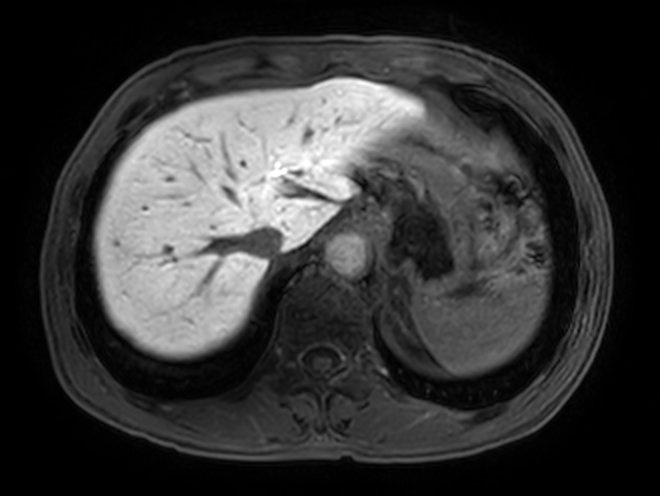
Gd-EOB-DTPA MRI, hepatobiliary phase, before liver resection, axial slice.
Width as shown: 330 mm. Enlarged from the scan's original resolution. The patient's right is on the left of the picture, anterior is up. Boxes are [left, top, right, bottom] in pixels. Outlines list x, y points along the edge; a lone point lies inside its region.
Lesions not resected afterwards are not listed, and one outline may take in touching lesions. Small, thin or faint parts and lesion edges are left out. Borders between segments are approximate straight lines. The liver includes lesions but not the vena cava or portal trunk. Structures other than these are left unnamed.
The liver is seen at outline 334,78 393,88 421,106 421,117 374,143 349,166 349,197 338,201 335,213 301,245 284,249 280,232 267,225 215,244 224,252 243,252 265,262 249,309 229,337 191,355 162,355 136,343 106,309 96,259 100,208 126,150 154,122 188,104 256,90 309,88. The spleen lies at outline 522,284 541,288 543,311 531,335 507,359 496,361 483,371 452,371 424,347 416,320 412,319 410,300 414,296 433,298 448,308 463,308 472,300 501,294 502,290 513,290.
No resected lesion lies on this slice.